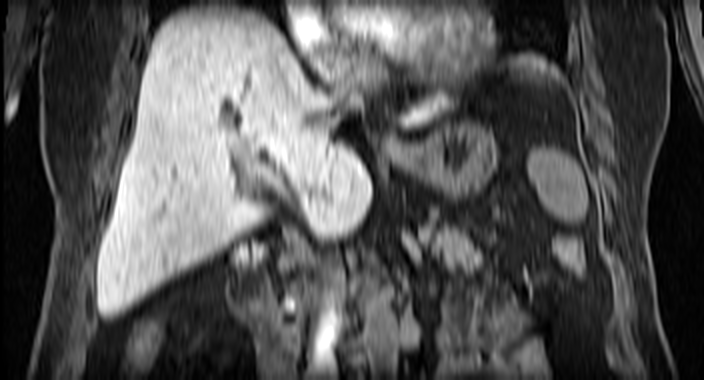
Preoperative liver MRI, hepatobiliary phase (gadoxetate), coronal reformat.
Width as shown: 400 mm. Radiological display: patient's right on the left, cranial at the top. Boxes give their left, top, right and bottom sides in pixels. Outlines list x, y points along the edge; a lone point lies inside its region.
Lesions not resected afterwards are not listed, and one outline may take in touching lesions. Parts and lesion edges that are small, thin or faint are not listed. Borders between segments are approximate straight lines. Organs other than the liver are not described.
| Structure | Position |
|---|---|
| S1 | outline (313, 142) (327, 142) (329, 148) (332, 143) (343, 143) (345, 148) (352, 148) (369, 175) (371, 199) (363, 220) (353, 228) (351, 236) (312, 236) (308, 230) (302, 201) (290, 183) (290, 175) (293, 169) (300, 167) |
| S2 | outline (417, 100) (454, 100) (455, 104) (437, 120) (427, 120) (424, 126) (403, 126) (406, 106) (414, 106) |
| S5 | outline (119, 184) (235, 185) (235, 195) (257, 201) (259, 215) (247, 236) (215, 252) (198, 268) (187, 268) (176, 279) (151, 289) (129, 310) (97, 311) (100, 244) (110, 225) |
| S8 | outline (198, 0) (229, 0) (259, 11) (299, 64) (307, 88) (326, 95) (331, 109) (321, 126) (305, 133) (309, 151) (287, 178) (278, 168) (235, 168) (236, 184) (121, 184) (156, 33) (174, 11) |
No resected lesion lies on this slice.